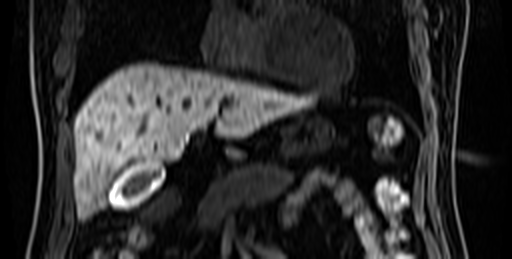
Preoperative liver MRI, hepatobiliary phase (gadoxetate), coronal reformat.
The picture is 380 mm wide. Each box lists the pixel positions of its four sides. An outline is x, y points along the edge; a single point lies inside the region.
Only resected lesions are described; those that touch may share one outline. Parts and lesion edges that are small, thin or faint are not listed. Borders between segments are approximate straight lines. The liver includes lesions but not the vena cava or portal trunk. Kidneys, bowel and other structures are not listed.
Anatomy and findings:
- Liver: outline (138, 61) (250, 81) (279, 93) (310, 93) (315, 99) (309, 108) (267, 120) (244, 137) (221, 137) (217, 117) (205, 128) (193, 128) (172, 161) (129, 161) (123, 165) (111, 179) (101, 209) (79, 218) (74, 193) (74, 122) (103, 81) (124, 65)